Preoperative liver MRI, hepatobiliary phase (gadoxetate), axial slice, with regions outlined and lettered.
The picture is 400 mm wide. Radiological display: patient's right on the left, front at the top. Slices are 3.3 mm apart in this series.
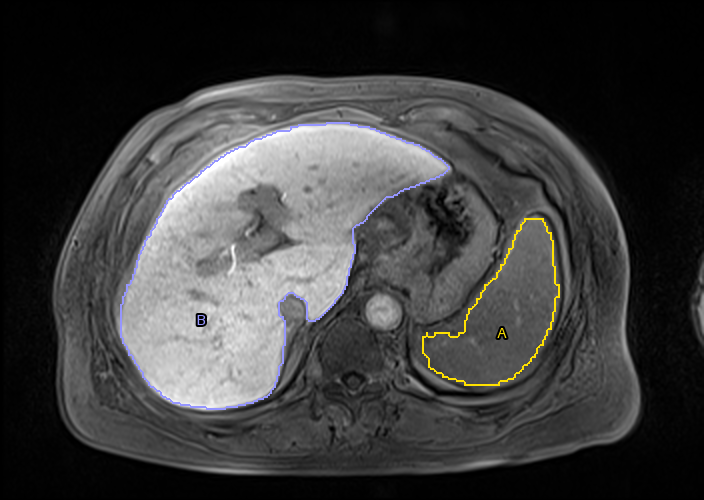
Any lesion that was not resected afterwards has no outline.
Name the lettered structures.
A: spleen
B: liver